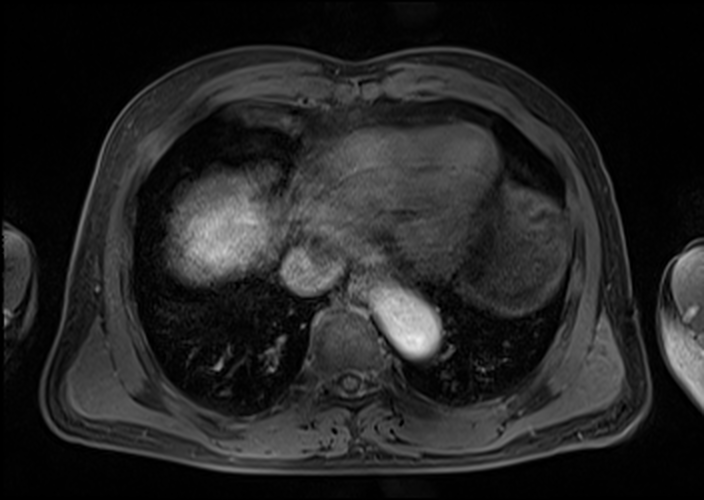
Hepatobiliary-phase MRI of the liver with Gd-EOB-DTPA, transverse slice.
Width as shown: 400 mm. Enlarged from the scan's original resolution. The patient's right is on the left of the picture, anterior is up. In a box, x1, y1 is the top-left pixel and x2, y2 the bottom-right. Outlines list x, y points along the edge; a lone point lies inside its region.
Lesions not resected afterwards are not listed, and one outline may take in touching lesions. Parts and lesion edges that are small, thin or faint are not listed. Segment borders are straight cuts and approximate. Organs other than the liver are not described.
S4: outline 238,190 245,192 263,216 265,235 261,239 194,217 204,211 210,200. S8 is seen at outline 192,218 257,238 259,247 247,263 231,271 192,277 184,267 184,232.